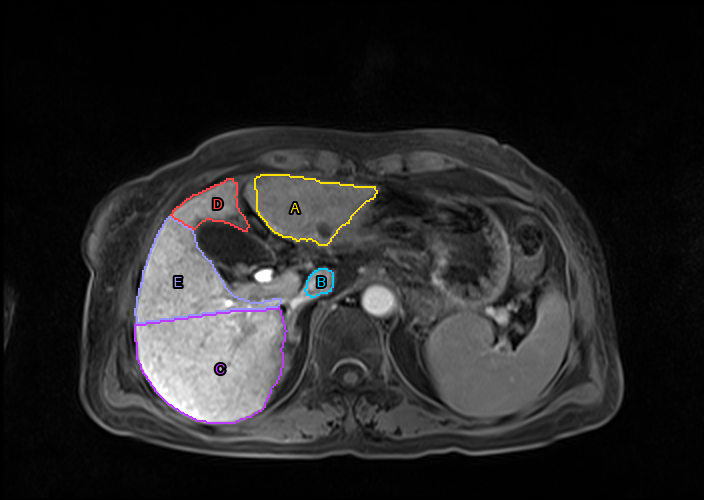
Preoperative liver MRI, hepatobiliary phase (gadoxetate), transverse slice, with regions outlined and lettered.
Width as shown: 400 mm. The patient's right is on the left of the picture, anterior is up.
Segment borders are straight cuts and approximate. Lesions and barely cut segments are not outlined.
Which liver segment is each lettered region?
A: S3
B: S1
C: S6
D: S4
E: S5